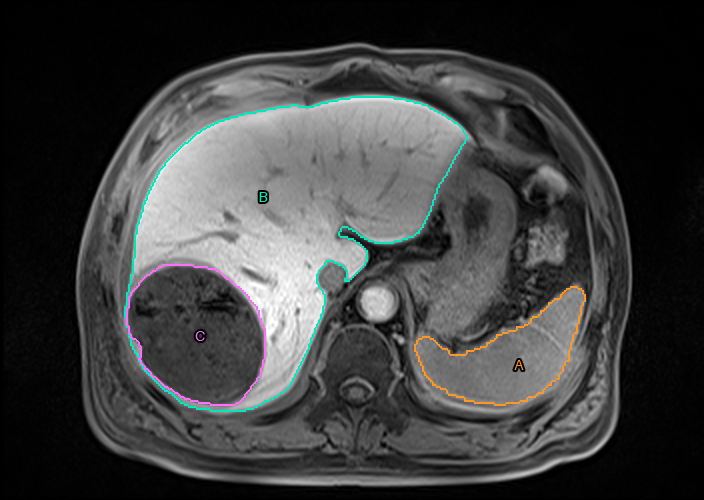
Gd-EOB-DTPA MRI, hepatobiliary phase, before liver resection, transverse slice, with regions outlined and lettered.
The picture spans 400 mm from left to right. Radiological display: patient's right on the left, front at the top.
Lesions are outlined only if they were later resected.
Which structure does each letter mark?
A: spleen
B: liver
C: focal liver lesion (later resected)